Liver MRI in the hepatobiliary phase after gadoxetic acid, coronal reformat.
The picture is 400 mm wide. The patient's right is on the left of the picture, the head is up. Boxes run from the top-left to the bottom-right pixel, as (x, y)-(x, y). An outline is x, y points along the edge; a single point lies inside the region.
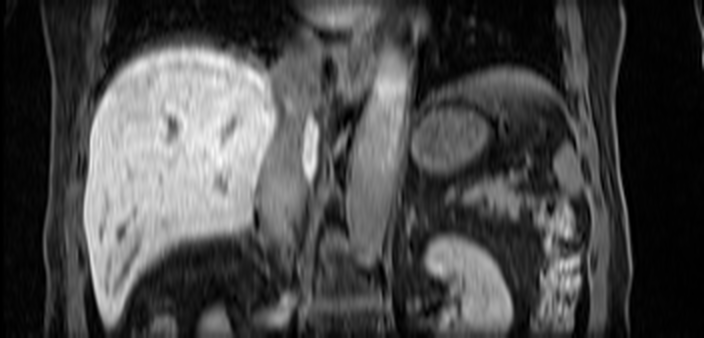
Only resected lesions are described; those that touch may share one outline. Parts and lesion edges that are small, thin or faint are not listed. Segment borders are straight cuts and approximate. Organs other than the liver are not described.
Segment I: (300, 111)-(319, 179). Segment V: (82, 153)-(267, 337). Segment VIII lies at (88, 37)-(279, 153).
This slice passes through no resected lesion.